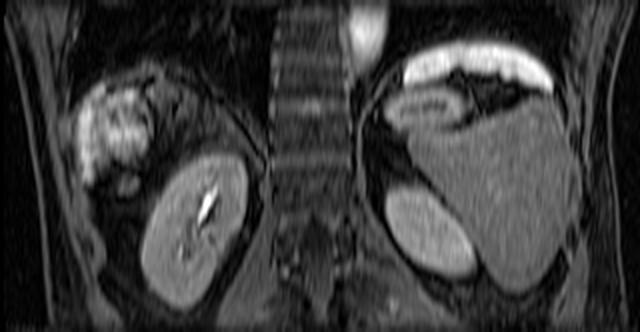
Gadoxetic acid (Gd-EOB-DTPA) enhanced liver MRI, hepatobiliary phase, coronal reconstruction from the axial series.
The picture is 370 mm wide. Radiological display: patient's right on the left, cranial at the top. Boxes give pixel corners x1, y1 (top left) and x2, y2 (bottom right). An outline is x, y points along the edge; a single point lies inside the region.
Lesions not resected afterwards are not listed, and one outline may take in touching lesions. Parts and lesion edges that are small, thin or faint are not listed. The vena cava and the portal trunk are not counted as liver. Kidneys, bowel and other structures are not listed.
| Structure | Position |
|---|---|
| liver | x1=404 y1=47 x2=551 y2=87 |
| spleen | x1=410 y1=104 x2=569 y2=289 |
No lesion that was later resected is cut by this slice.